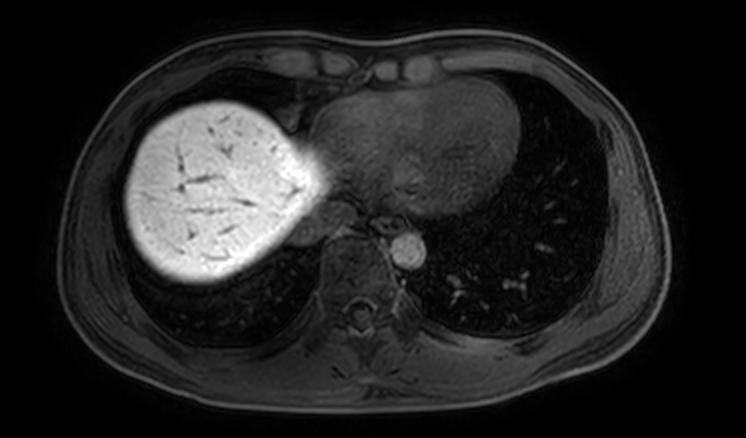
Preoperative liver MRI, hepatobiliary phase (gadoxetate), axial image.
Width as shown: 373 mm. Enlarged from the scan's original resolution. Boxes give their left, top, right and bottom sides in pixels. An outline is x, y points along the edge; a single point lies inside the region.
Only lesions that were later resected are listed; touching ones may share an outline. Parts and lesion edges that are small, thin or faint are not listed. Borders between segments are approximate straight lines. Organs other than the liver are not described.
Couinaud segment II lies at outline (314, 160) (317, 162) (317, 165) (323, 170) (323, 173) (325, 174) (327, 181) (329, 182) (325, 195) (317, 203) (316, 203) (316, 184) (314, 183). Couinaud segment IV is seen at outline (194, 102) (229, 102) (253, 108) (268, 122) (277, 124) (294, 146) (313, 158) (315, 205) (306, 205) (164, 119). Couinaud segment VII occupies outline (272, 248) (277, 249) (263, 261) (207, 281) (192, 283) (160, 273) (193, 266) (200, 262) (225, 260) (248, 252) (265, 252). Couinaud segment VIII lies at outline (162, 118) (311, 209) (279, 247) (167, 271) (154, 269) (130, 247) (124, 225) (124, 186) (138, 144).
No resected lesion lies on this slice.